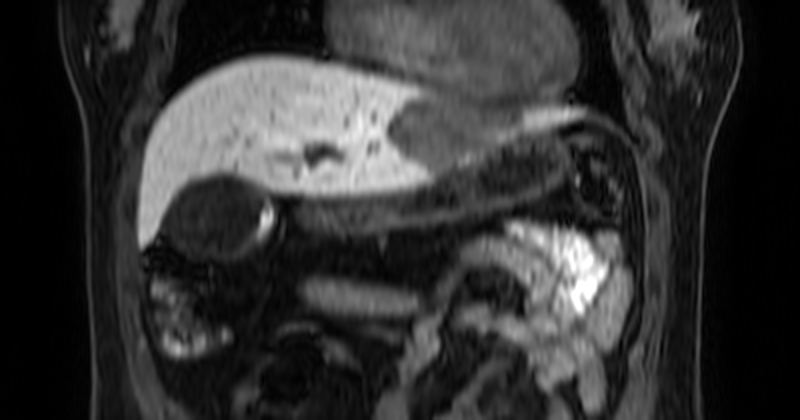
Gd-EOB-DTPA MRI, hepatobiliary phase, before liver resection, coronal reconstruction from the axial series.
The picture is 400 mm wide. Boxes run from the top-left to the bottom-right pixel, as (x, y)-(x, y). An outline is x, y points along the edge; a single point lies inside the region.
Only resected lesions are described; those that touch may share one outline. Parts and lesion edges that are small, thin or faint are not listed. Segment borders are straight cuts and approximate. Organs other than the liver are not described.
Couinaud segment II is seen at (342, 76)-(581, 147). Couinaud segment III: (312, 148)-(513, 195). Couinaud segment IV is seen at outline (253, 56) (296, 56) (299, 60) (338, 64) (361, 73) (361, 110) (341, 147) (321, 143) (303, 153) (307, 164) (323, 164) (325, 160) (311, 195) (302, 191) (271, 191) (240, 175) (197, 175) (190, 167) (188, 88) (217, 68). Couinaud segment V occupies outline (144, 168) (192, 168) (197, 178) (185, 183) (171, 197) (149, 242) (139, 243) (138, 205). Couinaud segment VIII occupies (144, 88)-(191, 167). The focal liver lesion is seen at (386, 92)-(521, 183), located in Couinaud segment II, extending into Couinaud segment III, 69 mm across on this slice, darker than the surrounding parenchyma.